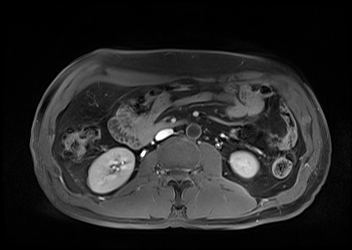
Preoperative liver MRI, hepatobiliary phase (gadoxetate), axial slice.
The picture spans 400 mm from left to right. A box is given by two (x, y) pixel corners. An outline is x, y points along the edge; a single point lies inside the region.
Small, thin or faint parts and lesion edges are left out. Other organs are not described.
The right paraspinal musculature lies at (100, 186)-(173, 217). Left paraspinal musculature: (183, 183)-(254, 217).